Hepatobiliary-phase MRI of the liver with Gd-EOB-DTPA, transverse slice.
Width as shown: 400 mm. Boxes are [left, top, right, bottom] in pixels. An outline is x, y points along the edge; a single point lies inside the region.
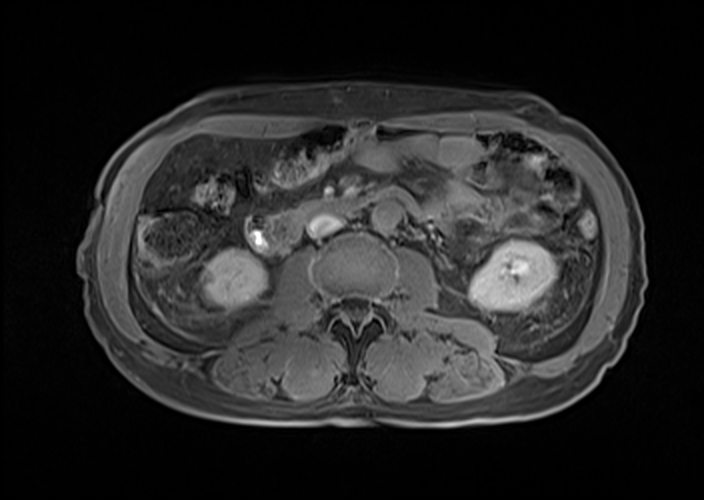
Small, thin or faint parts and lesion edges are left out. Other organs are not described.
The right back muscle group (paraspinal) is seen at outline 282,338 295,338 312,348 327,344 337,350 345,360 343,379 338,377 333,387 311,399 290,399 277,383 266,387 259,397 246,397 220,381 218,368 224,360 269,348. Left back muscle group (paraspinal): outline 416,338 495,364 503,376 501,383 485,395 434,401 430,397 432,384 444,380 430,377 425,389 413,397 378,397 378,388 370,379 368,352 386,340 413,344.